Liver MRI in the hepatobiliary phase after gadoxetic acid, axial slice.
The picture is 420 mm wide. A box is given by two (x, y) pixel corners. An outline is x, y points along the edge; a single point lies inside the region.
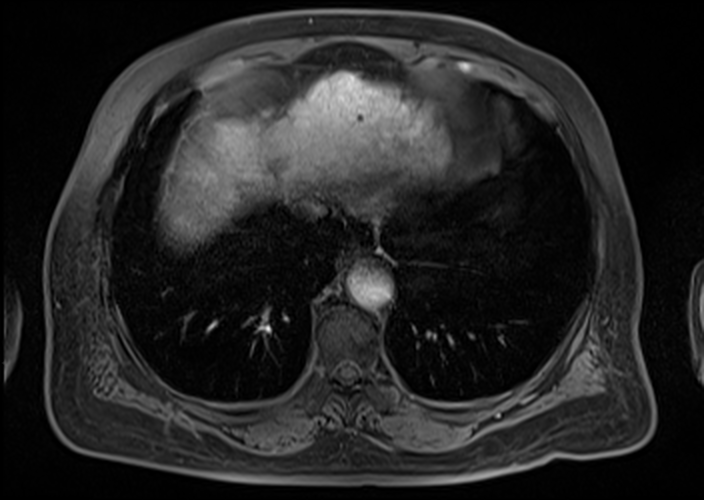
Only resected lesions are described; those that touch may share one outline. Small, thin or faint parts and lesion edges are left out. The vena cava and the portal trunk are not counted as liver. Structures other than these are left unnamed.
On this slice:
- Liver: outline (338, 70) (387, 88) (394, 100) (439, 136) (441, 153) (379, 165) (348, 161) (313, 181) (280, 181) (272, 163) (273, 185) (258, 187) (238, 181) (233, 209) (213, 227) (196, 225) (186, 213) (186, 182) (220, 126) (251, 126) (261, 136) (283, 120) (322, 78) (335, 76)
No resected lesion lies on this slice.